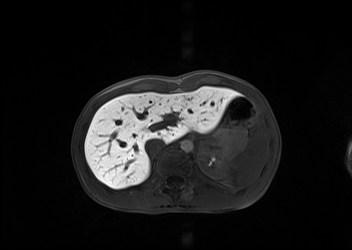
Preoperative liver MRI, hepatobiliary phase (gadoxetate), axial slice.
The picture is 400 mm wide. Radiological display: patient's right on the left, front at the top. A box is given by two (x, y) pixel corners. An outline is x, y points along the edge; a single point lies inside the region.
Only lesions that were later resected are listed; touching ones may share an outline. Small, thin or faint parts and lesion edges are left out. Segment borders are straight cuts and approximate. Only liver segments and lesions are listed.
S1 is seen at (171, 133). S2 is seen at (201, 110). S4 is seen at (160, 108). S7 lies at (120, 166). S8: (121, 120).
This slice passes through no resected lesion.